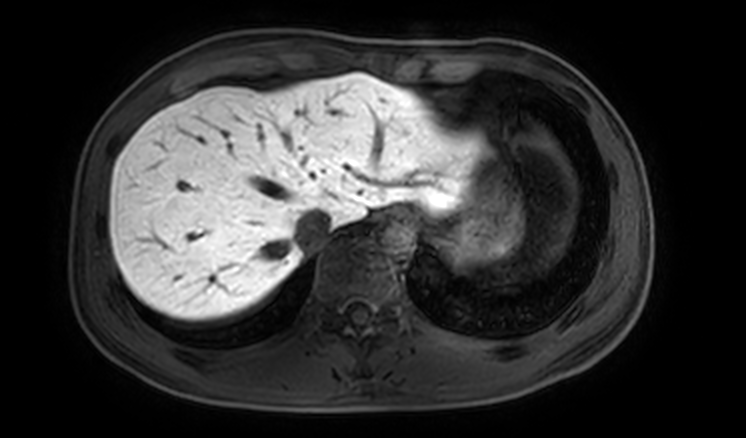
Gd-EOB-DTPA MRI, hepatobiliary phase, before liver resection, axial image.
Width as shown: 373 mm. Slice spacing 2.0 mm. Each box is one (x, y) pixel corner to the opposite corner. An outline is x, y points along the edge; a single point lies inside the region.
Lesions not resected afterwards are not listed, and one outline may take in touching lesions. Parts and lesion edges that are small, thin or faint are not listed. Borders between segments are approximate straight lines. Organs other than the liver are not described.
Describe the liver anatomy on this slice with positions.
Segment 1 lies at outline 326,194 343,194 355,198 360,202 365,202 371,211 363,221 344,223 334,229 330,216 323,209 316,207 316,204. Segment 2: (296, 72) to (481, 217). Segment 4: outline 222,84 252,90 281,90 295,84 313,209 296,203 158,113 162,106 183,102 198,90. Segment 7 is seen at outline 296,244 301,244 303,257 293,275 253,307 207,321 180,321 158,313 132,297 126,283 130,278. Segment 8 is seen at outline 154,112 296,204 305,206 309,211 297,224 299,243 126,279 118,265 114,241 116,162.
This slice passes through no resected lesion.